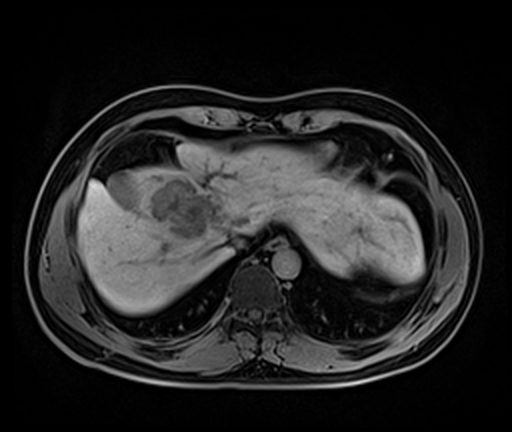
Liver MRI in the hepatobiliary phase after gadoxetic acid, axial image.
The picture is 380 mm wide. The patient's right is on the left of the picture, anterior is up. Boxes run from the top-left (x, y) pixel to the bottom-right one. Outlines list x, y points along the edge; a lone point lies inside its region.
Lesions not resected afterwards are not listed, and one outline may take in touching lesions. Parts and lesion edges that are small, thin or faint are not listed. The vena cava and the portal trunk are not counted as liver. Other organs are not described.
The liver occupies (76, 144) to (425, 313). Lesion: (150, 180) to (211, 239), longest diameter 48 mm here, hypointense relative to the liver.